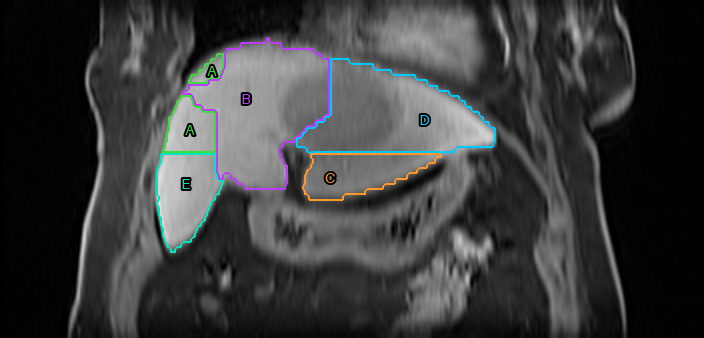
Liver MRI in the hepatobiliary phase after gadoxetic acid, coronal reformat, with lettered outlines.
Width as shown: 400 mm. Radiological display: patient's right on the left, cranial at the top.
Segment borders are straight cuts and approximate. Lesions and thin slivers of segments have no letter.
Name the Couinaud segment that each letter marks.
A: segment 8
B: segment 4
C: segment 3
D: segment 2
E: segment 5